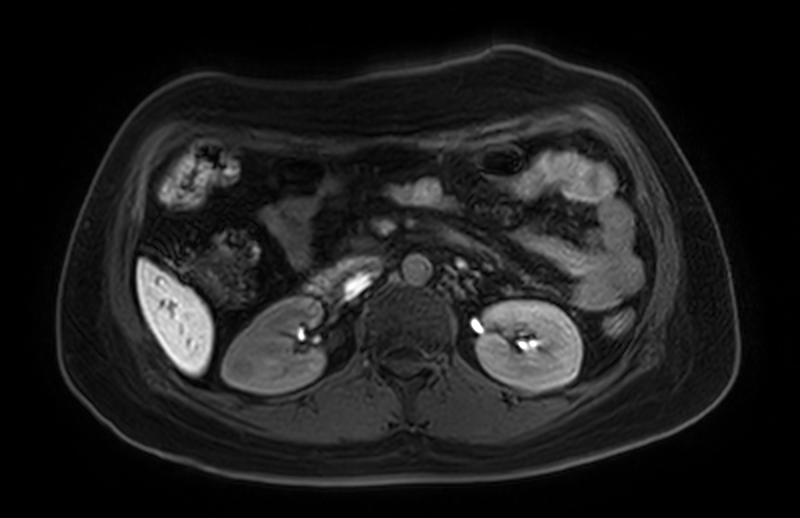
Gd-EOB-DTPA MRI, hepatobiliary phase, before liver resection, axial slice.
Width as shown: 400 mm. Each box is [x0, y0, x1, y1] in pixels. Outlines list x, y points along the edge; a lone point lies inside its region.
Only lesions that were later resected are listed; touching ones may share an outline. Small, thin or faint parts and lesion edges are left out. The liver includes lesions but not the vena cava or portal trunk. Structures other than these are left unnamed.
The liver lies at [138, 260, 211, 373]. Right paraspinal muscle group: [240, 380, 401, 439]. The left paraspinal muscle group is seen at outline 454,374 484,394 507,398 510,406 556,398 567,398 569,403 499,437 440,437 428,431 427,421 412,419 412,400 418,390 433,386 447,402 446,382.
No resected lesion lies on this slice.